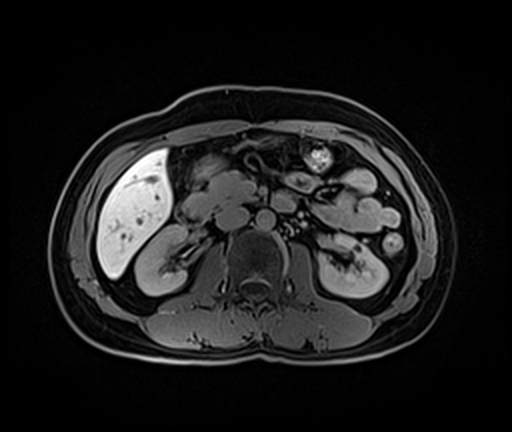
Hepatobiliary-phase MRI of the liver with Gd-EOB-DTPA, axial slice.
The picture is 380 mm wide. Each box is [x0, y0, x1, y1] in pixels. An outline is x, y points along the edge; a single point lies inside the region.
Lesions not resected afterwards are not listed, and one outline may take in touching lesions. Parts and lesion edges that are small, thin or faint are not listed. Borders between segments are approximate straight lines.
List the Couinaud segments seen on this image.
S5 and S6.
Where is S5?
Outline 158,150 165,150 163,167 171,192 171,207 167,217 143,221 100,219 102,208 118,180 144,156.
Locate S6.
Outline 100,220 104,222 163,221 135,250 123,271 117,277 110,277 104,271 98,259 96,240 98,239.
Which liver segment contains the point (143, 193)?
S5.